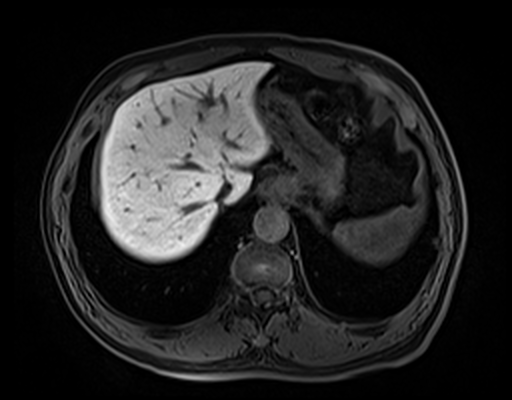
Gadoxetic acid (Gd-EOB-DTPA) enhanced liver MRI, hepatobiliary phase, axial slice.
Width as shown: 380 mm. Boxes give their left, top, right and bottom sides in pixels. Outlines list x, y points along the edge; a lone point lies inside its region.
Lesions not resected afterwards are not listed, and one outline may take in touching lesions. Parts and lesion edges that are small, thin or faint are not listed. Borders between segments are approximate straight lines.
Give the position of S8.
Outline (114, 118) (137, 128) (188, 162) (219, 176) (223, 183) (215, 197) (177, 207) (102, 213) (102, 150).
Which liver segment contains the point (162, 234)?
S7.
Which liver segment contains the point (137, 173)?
S8.
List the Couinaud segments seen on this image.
S1, S2, S4, S7 and S8.